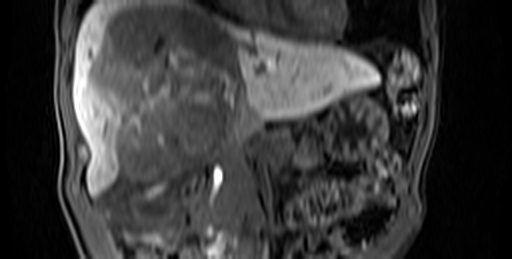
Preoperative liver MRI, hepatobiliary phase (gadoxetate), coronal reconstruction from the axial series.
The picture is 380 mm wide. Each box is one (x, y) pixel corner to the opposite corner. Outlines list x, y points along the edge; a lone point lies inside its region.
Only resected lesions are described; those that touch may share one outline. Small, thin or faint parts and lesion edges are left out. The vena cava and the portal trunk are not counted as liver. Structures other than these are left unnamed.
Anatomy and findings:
- Liver: outline 94,0 189,0 204,16 232,28 343,45 363,61 377,61 373,67 379,69 381,83 376,92 329,100 313,116 265,120 252,141 211,157 204,173 156,185 117,177 99,191 101,197 92,197 86,180 92,146 80,132 72,90 80,39 76,29
- Focal liver lesion: outline 148,0 194,8 237,37 233,51 241,95 231,136 241,144 238,149 210,149 206,165 174,181 133,181 118,168 118,134 130,124 130,106 105,92 94,75 110,21 127,4; longest diameter 137 mm here; hypointense relative to the liver